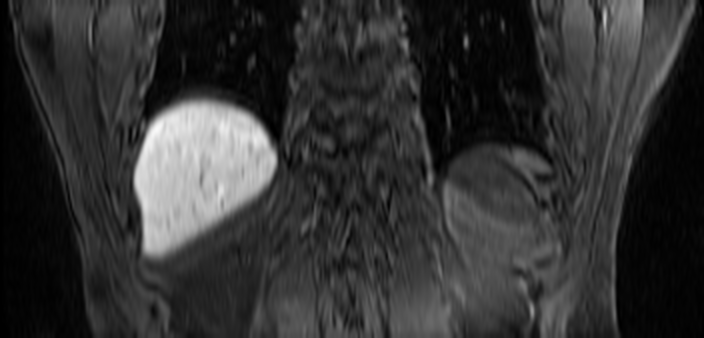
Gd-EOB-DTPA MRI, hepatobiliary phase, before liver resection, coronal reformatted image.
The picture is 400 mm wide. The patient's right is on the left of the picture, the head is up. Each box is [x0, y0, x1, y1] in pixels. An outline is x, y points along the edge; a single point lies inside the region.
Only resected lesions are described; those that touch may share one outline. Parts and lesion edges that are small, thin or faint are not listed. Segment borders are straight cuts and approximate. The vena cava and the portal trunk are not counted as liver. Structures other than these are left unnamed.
The liver lies at outline 187,100 216,100 219,106 234,106 237,111 252,116 263,128 273,149 275,167 259,194 253,194 250,200 229,210 227,220 220,226 213,226 204,237 191,237 170,258 143,258 142,254 146,252 144,217 134,183 138,159 152,122 173,106 184,106. The spleen occupies outline 473,158 492,158 495,164 504,164 505,178 513,180 515,185 525,186 523,194 527,196 529,209 517,210 514,216 497,216 476,194 468,194 462,175.
No lesion that was later resected is cut by this slice.